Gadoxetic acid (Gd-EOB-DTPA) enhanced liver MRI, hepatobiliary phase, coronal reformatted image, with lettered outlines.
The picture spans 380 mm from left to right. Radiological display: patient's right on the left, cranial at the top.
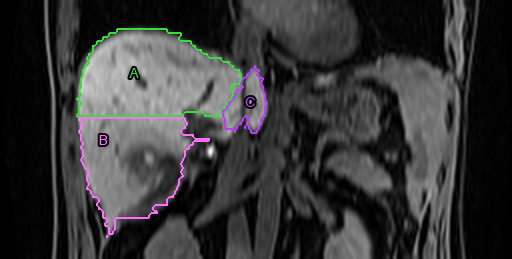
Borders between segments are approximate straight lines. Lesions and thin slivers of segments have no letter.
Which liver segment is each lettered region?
A: Couinaud segment VIII
B: Couinaud segment V
C: Couinaud segment I